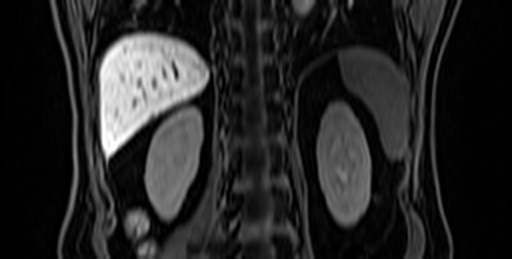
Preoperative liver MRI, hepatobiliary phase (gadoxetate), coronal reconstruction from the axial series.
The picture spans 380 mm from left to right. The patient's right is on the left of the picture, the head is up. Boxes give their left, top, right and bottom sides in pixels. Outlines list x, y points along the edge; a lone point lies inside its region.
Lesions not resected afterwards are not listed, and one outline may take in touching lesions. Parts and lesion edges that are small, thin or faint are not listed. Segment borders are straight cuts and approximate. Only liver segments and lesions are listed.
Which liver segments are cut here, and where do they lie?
Segment VI (right posterior section, inferior) lies at outline (100, 81) (205, 81) (205, 83) (188, 100) (181, 100) (179, 104) (173, 104) (171, 108) (165, 108) (157, 116) (151, 116) (145, 124) (141, 124) (122, 145) (118, 145) (108, 156) (104, 152) (102, 144). Segment VII (right posterior section, superior) lies at left=100, top=32, right=207, bottom=80.
This slice passes through no resected lesion.